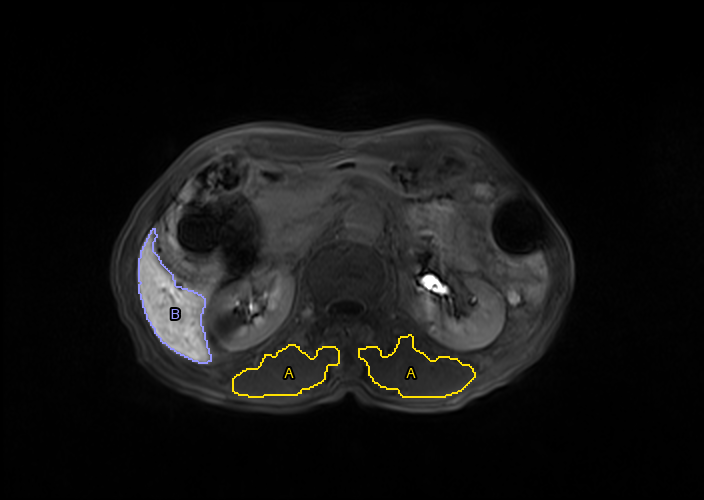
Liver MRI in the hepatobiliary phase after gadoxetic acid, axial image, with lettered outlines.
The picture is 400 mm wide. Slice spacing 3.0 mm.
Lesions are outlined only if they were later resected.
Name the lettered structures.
A: paraspinal muscle group
B: liver